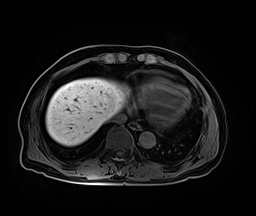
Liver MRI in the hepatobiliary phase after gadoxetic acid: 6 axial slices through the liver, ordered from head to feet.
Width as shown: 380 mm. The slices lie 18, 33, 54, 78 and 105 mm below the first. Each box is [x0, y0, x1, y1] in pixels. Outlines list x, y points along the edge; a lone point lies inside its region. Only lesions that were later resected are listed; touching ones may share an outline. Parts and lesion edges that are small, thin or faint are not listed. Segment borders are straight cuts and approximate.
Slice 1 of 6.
Cuts segments II, IV, VII and VIII.
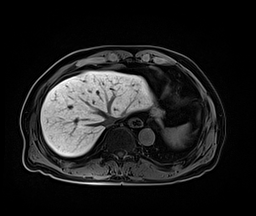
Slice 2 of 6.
Cuts segments II, IV, VII and VIII.
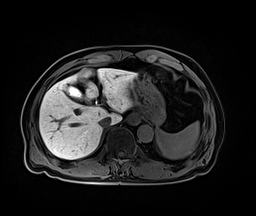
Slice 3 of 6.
Cuts segments I, III, IV, VII and VIII. Focal liver lesion at [78, 68, 93, 77], lying in segment IV, longest diameter 25 mm here.
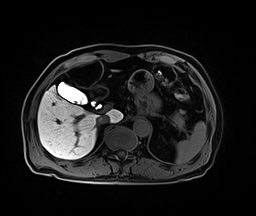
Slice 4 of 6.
Cuts segments I, V and VI.
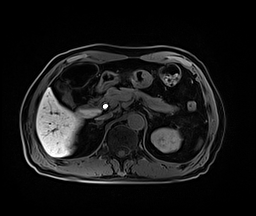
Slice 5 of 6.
Cuts segments V and VI.
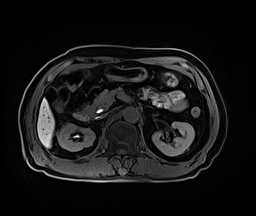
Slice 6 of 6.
Cuts the liver.
Summary: focal liver lesion in segment IV, up to 26 mm across; later resected.